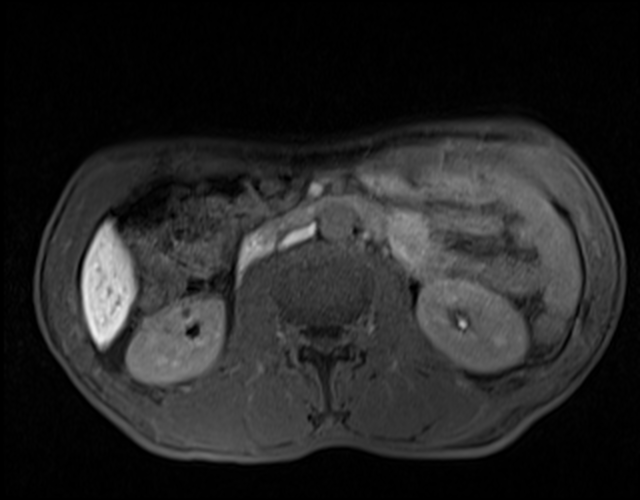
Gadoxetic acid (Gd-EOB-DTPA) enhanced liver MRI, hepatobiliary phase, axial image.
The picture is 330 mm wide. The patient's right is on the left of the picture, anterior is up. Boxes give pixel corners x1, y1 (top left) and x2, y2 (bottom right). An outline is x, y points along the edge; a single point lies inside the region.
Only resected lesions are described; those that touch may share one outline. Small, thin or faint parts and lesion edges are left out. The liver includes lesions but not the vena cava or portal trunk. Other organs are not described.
{"liver": "x1=82 y1=218 x2=137 y2=351", "right paraspinal muscle group (erector spinae)": "(269, 408)", "left paraspinal muscle group (erector spinae)": "(396, 404)"}
This slice passes through no resected lesion.